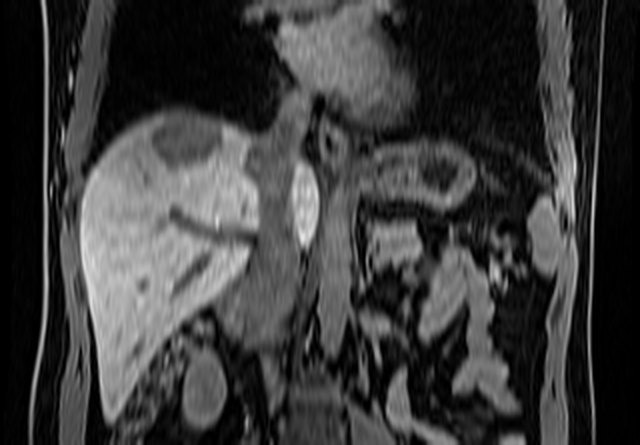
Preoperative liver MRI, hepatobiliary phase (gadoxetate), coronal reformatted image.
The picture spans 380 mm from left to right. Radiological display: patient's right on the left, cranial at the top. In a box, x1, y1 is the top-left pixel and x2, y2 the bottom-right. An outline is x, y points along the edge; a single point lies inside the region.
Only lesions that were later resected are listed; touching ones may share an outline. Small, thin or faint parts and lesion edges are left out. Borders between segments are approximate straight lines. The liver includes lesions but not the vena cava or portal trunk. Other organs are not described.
{"liver": "outline 167,106 222,116 230,126 245,132 255,168 251,180 257,188 259,211 252,227 231,221 225,233 247,249 243,266 215,297 188,313 165,335 131,385 119,413 107,419 80,251 82,203 94,168 116,137 145,116 158,116 and outline 295,162 306,162 311,168 319,193 315,231 306,247 298,241 288,216 288,198", "spleen": "outline 539,197 549,198 551,211 557,223 555,231 561,244 550,277 545,277 536,266 532,256 532,233 528,231 530,218 540,205", "lesion": "outline 165,111 204,111 207,116 222,116 221,150 194,171 190,166 167,171 152,150 150,132 154,127 136,125 137,121 156,121 159,126; lying in segment VIII; longest diameter 54 mm here; hypointense relative to the liver"}